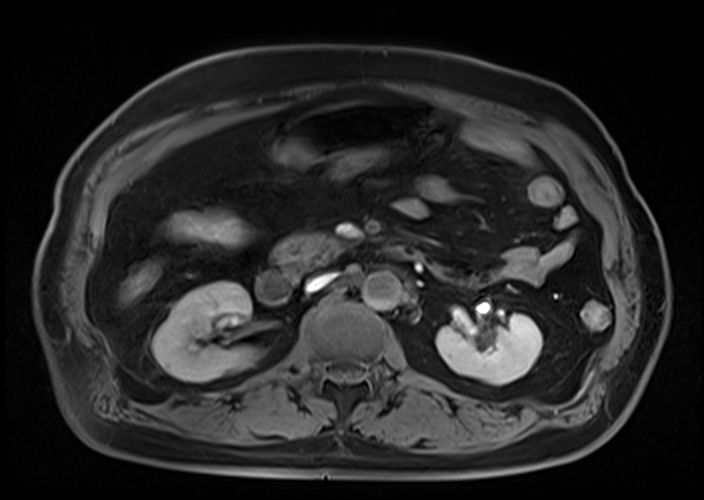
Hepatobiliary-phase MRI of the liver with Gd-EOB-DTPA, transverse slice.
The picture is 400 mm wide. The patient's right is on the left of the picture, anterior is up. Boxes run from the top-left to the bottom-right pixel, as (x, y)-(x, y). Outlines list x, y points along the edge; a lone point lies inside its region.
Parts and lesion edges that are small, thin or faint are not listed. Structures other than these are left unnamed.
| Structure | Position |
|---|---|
| right back muscle group (paraspinal) | (174, 388)-(335, 441) |
| left back muscle group (paraspinal) | (352, 394)-(517, 447) |